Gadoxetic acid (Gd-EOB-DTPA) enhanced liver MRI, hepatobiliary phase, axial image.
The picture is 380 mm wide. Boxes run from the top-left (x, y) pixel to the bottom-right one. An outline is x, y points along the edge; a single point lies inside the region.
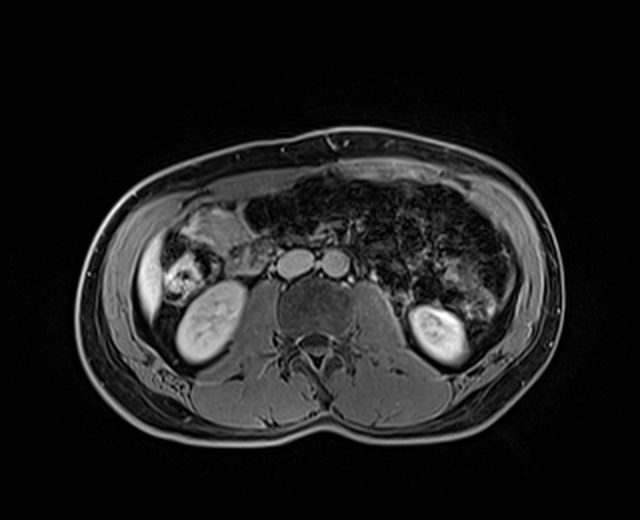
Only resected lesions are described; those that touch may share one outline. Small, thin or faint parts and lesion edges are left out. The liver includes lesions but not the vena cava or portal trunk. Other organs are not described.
The liver lies at (138, 236) to (163, 315). The right paraspinal muscle group (erector spinae) lies at (194, 366) to (317, 427). The left paraspinal muscle group (erector spinae) lies at (330, 360) to (449, 421).